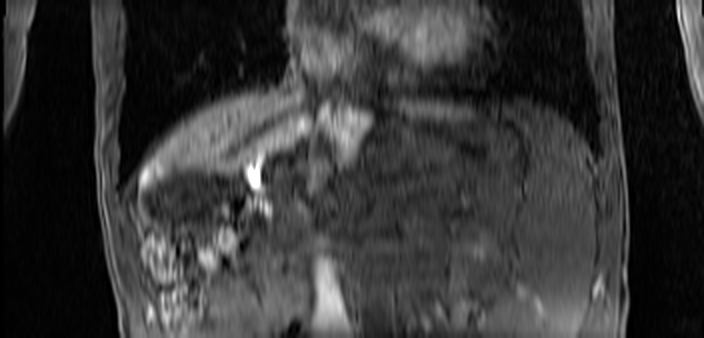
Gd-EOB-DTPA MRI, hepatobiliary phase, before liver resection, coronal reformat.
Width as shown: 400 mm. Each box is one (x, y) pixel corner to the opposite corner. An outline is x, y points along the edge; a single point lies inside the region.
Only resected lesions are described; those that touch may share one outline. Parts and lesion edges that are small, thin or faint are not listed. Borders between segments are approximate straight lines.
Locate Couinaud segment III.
Outline 335,153 357,153 357,157 355,159 354,163 347,163 344,168 342,167 342,165 340,163 331,163 329,165 329,167 327,168 324,162 324,159 325,158 333,158.
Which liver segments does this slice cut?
Couinaud segments I, II, III, IV and VIII.
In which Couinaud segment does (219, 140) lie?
Couinaud segment VIII.
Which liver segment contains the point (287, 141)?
Couinaud segment IV.
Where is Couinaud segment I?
Outline 309,153 333,154 333,157 325,157 323,159 327,172 321,175 316,189 308,188 310,180 305,179 304,175 296,167 298,159 307,158.
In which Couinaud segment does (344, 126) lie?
Couinaud segment II.